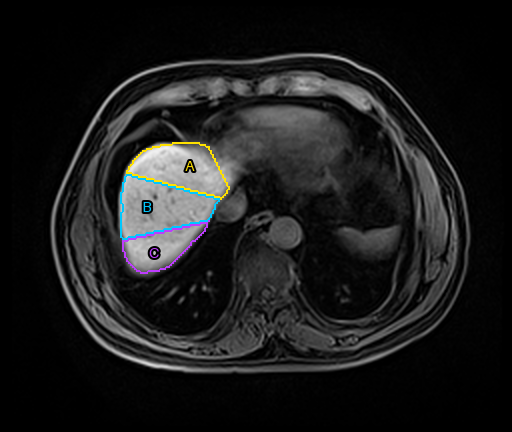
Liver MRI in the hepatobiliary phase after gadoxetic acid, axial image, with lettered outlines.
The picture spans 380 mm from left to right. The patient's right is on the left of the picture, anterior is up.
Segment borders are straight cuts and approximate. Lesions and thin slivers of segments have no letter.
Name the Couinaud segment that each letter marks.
A: segment 4
B: segment 8
C: segment 7